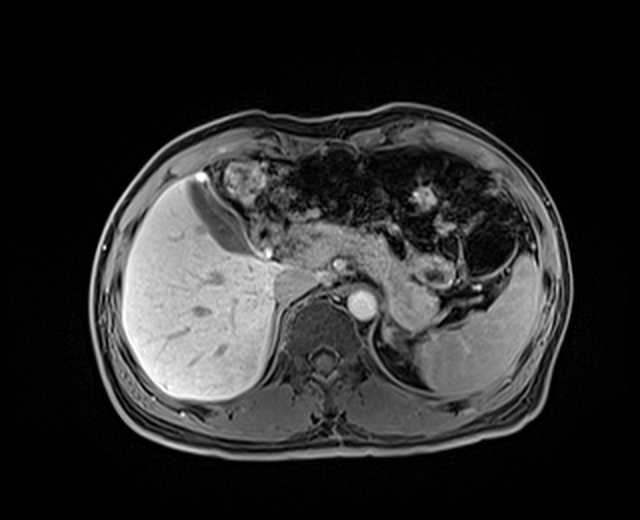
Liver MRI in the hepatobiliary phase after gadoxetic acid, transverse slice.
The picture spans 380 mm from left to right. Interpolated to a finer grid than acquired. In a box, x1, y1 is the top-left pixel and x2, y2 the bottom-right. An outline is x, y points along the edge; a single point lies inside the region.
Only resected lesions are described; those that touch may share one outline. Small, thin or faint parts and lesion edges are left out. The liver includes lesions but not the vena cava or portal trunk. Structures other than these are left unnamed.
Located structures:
- Liver: x1=122 y1=182 x2=277 y2=399
- Spleen: outline 522,256 531,260 537,276 537,317 517,351 487,383 469,393 436,391 418,367 416,348 436,334 461,330 466,322 489,312 510,285 514,266
No resected lesion lies on this slice.